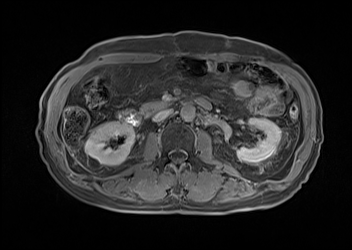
Gadoxetic acid (Gd-EOB-DTPA) enhanced liver MRI, hepatobiliary phase, transverse slice.
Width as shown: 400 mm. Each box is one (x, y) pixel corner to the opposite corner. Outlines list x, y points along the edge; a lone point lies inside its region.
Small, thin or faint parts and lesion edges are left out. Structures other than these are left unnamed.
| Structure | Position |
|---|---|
| right paraspinal muscle group (erector spinae) | outline 160,173 171,174 174,183 170,189 165,190 164,198 154,202 145,201 137,193 133,195 132,200 115,197 104,188 108,182 125,180 132,184 139,174 |
| left paraspinal muscle group (erector spinae) | outline 188,172 211,175 216,173 226,180 232,179 247,184 251,192 244,197 221,201 218,195 223,191 220,189 210,200 195,202 188,198 189,191 182,184 182,175 |